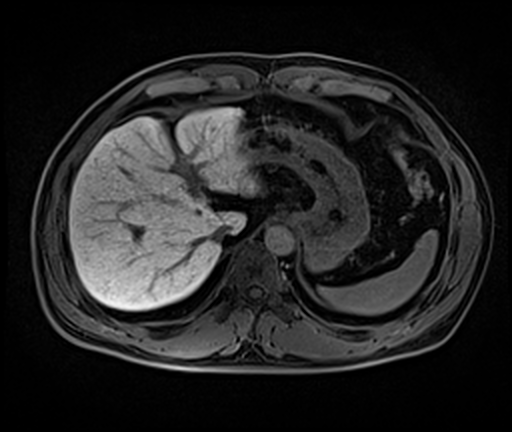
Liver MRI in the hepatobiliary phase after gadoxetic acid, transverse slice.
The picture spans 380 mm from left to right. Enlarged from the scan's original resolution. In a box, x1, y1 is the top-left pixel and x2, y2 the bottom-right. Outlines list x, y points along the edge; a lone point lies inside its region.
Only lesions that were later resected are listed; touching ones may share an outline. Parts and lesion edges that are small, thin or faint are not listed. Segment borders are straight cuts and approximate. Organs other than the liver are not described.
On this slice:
- Segment I: outline 220,210 237,210 238,212 243,212 245,214 245,225 243,226 243,229 237,233 232,233 227,225 214,227 212,225 212,220 210,219 210,212 219,212
- Segment III: outline 212,108 237,108 241,112 237,120 239,153 245,158 247,171 255,184 255,189 251,193 212,189 178,143 178,122 192,112 203,112
- Segment IV: outline 142,116 159,122 175,154 171,169 183,178 185,189 192,198 201,198 205,202 211,210 209,213 140,183 90,155 96,144 110,130
- Segment VII: outline 202,238 209,238 219,246 219,255 211,271 193,291 157,307 120,309 106,305 86,289 78,273 78,268
- Segment VIII: outline 88,156 140,184 209,214 211,225 215,229 209,237 76,267 70,245 70,198 76,176
No lesion that was later resected is cut by this slice.